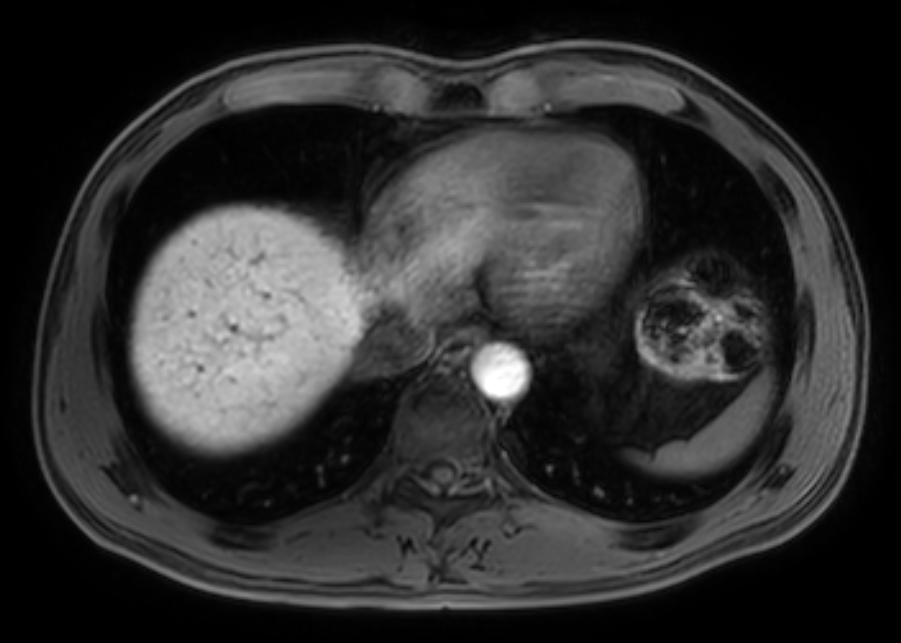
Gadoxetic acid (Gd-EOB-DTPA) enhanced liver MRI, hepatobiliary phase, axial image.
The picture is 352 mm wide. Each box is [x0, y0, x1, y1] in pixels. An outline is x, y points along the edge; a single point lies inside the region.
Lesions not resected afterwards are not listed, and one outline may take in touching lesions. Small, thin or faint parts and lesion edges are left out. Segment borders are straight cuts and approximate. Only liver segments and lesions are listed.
{"segment IV": "outline 231,207 288,214 326,239 360,296 357,333 156,258 189,224", "segment VII": "outline 339,370 288,427 232,449 208,449 186,441 157,418 148,402", "segment VIII": "outline 155,258 356,334 346,362 338,370 148,401 134,365 133,329 140,291"}
No lesion that was later resected is cut by this slice.